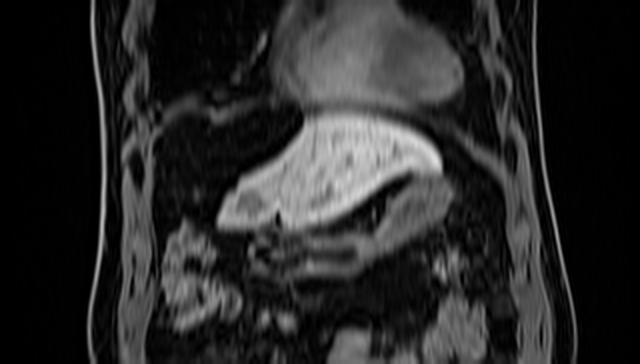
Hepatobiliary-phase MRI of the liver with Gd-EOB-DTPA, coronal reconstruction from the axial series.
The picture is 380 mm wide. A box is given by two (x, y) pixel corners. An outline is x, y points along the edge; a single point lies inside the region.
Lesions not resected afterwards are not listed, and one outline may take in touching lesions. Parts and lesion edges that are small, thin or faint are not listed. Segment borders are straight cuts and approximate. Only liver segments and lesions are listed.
Segment II is seen at outline (325, 111) (368, 111) (371, 116) (398, 121) (400, 126) (408, 126) (419, 137) (425, 137) (433, 147) (437, 165) (429, 166) (426, 171) (399, 171) (396, 176) (304, 176) (310, 135) (306, 122) (313, 116) (322, 116). Segment III is seen at outline (301, 177) (387, 177) (387, 180) (381, 181) (374, 191) (369, 191) (348, 211) (341, 211) (339, 216) (331, 216) (329, 221) (317, 221) (315, 226) (303, 226) (300, 232) (289, 232) (280, 216) (280, 208). Segment IV lies at outline (305, 126) (309, 135) (303, 176) (281, 203) (275, 216) (271, 216) (265, 226) (220, 226) (220, 213) (226, 198) (238, 190) (242, 178) (250, 177) (269, 162) (276, 162).